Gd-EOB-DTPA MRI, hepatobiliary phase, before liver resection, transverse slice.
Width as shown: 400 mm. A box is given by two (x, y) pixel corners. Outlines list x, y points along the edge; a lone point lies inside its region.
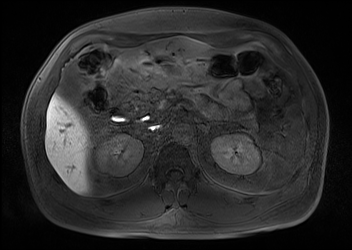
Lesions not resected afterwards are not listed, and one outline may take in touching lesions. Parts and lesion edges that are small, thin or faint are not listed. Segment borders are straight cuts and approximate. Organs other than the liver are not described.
S5 is seen at (45, 92)-(87, 165). S6 occupies outline (84, 155) (85, 155) (88, 189) (85, 192) (79, 193) (67, 185) (54, 166).
No lesion that was later resected is cut by this slice.